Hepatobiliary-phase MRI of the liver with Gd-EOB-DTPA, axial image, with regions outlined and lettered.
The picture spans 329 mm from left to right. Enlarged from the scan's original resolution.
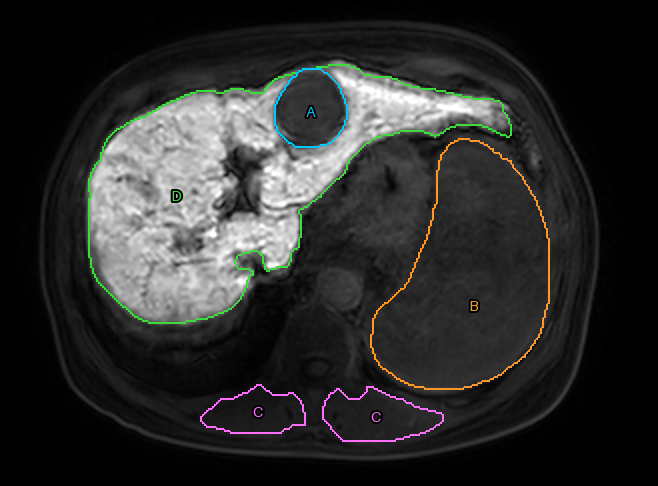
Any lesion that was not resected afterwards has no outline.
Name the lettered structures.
A: liver lesion (later resected)
B: spleen
C: paraspinal muscle group (erector spinae)
D: liver